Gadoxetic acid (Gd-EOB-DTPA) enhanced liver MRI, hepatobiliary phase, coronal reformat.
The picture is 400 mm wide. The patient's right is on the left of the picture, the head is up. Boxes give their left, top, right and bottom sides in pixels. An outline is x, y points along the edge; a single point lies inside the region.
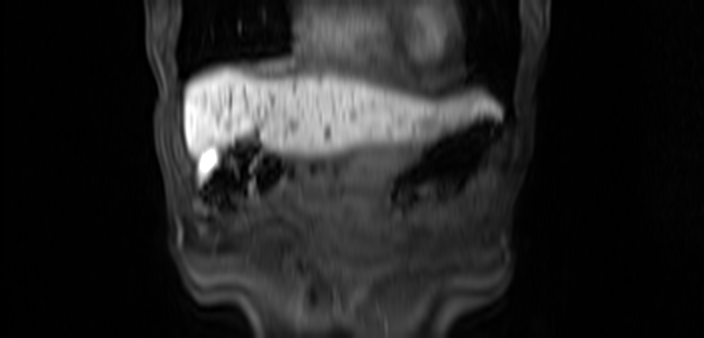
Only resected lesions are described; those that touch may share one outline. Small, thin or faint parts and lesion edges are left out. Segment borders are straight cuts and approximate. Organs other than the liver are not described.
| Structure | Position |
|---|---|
| segment II (left lateral section, superior) | left=298, top=79, right=503, bottom=110 |
| segment III (left lateral section, inferior) | left=258, top=111, right=505, bottom=157 |
| segment IV (left medial section) | outline (209, 69) (242, 69) (253, 79) (314, 79) (317, 88) (304, 105) (288, 115) (257, 120) (248, 136) (235, 136) (222, 147) (189, 147) (182, 109) (184, 91) |